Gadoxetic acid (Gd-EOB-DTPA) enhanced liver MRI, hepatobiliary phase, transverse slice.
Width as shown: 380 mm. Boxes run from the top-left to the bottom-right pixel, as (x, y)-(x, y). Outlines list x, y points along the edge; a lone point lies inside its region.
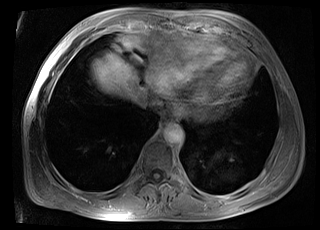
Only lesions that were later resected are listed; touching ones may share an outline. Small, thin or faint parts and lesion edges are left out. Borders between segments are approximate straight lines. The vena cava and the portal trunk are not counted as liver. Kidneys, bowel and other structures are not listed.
The liver is seen at outline (108, 55) (117, 56) (134, 71) (137, 81) (135, 87) (133, 88) (133, 96) (130, 97) (108, 92) (102, 89) (99, 85) (95, 77) (94, 63).
No resected lesion lies on this slice.